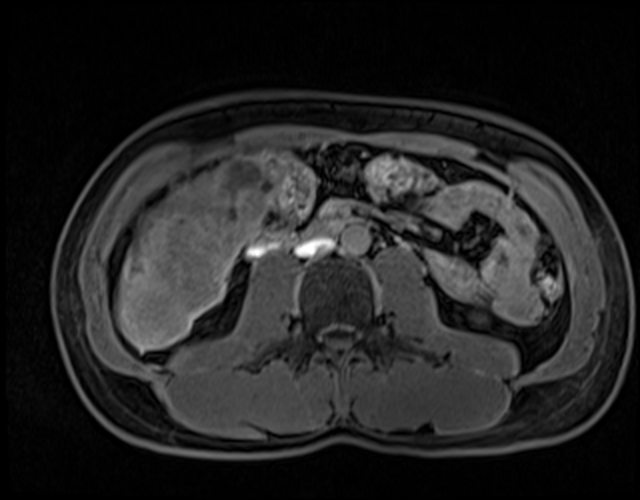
Preoperative liver MRI, hepatobiliary phase (gadoxetate), axial image.
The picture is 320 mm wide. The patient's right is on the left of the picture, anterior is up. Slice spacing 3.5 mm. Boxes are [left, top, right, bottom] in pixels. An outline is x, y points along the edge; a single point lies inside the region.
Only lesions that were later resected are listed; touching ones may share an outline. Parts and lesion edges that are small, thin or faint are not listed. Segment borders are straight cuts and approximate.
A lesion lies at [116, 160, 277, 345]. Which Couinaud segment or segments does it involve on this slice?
S5, partly also S6.
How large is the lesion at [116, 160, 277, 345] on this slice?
About 108 mm.
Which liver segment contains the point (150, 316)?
S6.
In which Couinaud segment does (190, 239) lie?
S5.
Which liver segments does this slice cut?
S5 and S6.